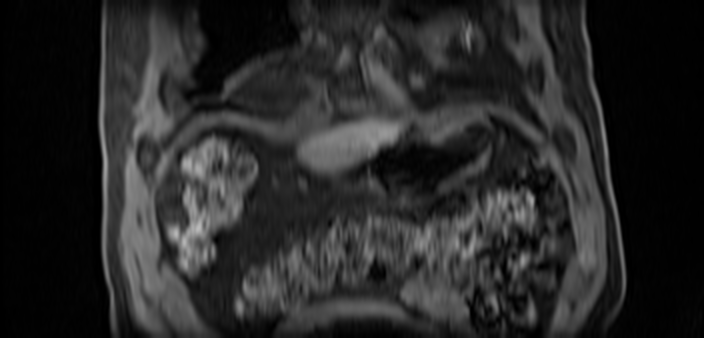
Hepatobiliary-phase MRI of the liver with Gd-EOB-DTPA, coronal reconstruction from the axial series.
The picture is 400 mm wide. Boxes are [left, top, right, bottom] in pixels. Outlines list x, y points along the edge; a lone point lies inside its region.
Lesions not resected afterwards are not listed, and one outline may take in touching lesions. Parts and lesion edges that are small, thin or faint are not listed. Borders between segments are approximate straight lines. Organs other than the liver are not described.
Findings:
- Segment II: outline 355,116 378,116 380,121 404,121 405,130 399,131 396,136 388,137 310,136 311,132 326,132 329,127 344,127 346,122 353,121
- Segment III: outline 309,137 386,137 387,146 373,152 371,157 363,157 352,168 339,168 336,173 315,173 302,157 298,157 298,143 306,143
This slice passes through no resected lesion.